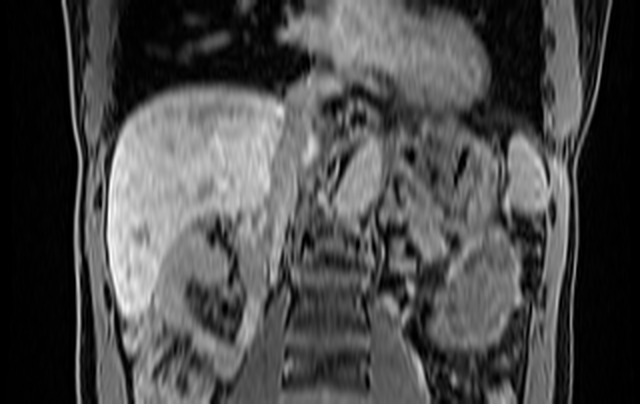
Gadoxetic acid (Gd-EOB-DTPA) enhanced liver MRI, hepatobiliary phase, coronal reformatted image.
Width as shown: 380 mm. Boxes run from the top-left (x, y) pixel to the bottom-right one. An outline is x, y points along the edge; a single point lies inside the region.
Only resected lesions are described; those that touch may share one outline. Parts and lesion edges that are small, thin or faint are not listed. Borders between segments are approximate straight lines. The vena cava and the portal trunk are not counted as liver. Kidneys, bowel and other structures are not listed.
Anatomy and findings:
- Liver: outline 185,86 234,86 237,91 250,91 261,101 274,101 283,107 283,119 277,127 281,135 267,167 267,195 261,198 258,211 203,216 179,231 173,246 163,253 149,306 138,317 123,317 112,286 106,246 106,193 116,142 124,122 139,106 171,91 182,91 and point (314, 152)
- Spleen: outline 519,131 523,132 521,140 533,147 539,165 543,167 545,205 536,211 529,211 526,206 519,206 512,200 508,162 510,147 513,141 518,140
No lesion that was later resected is cut by this slice.